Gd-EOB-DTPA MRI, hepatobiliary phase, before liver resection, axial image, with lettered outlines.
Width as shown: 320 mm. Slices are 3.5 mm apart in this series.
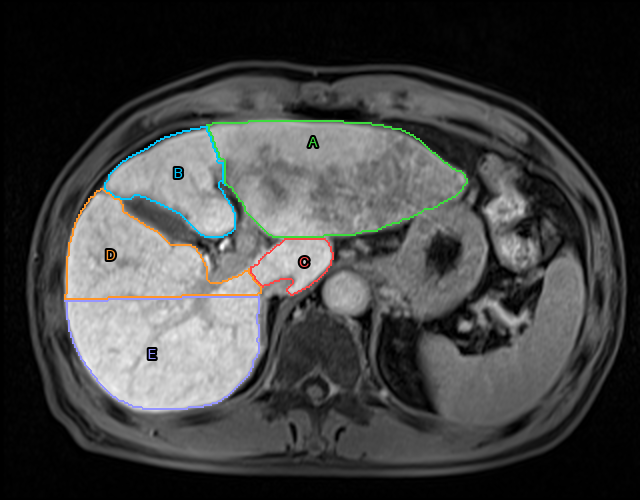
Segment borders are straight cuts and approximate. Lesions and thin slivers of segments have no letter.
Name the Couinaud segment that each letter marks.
A: segment III (left lateral section, inferior)
B: segment IV (left medial section)
C: segment I (caudate lobe)
D: segment V (right anterior section, inferior)
E: segment VI (right posterior section, inferior)